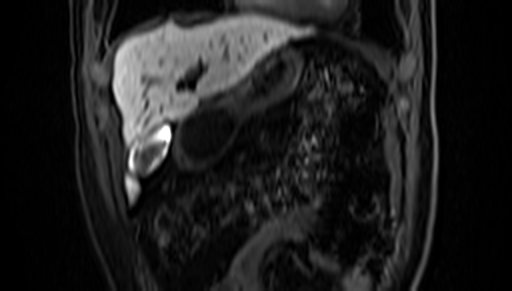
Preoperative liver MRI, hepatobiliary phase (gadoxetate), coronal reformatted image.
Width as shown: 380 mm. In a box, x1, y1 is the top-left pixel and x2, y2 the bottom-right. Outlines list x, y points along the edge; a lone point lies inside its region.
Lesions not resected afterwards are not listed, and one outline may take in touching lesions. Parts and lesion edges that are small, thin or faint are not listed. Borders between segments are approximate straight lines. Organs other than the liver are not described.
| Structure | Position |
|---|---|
| segment II | outline 245,12 312,28 315,35 287,39 251,68 208,68 206,57 218,43 214,37 220,20 |
| segment III | outline 208,69 251,69 251,71 246,72 230,88 223,88 212,96 199,96 196,92 198,82 |
| segment IV | outline 215,20 219,23 213,51 207,53 204,64 190,68 175,82 179,93 197,94 195,107 187,116 140,128 114,88 114,61 120,45 129,36 151,32 161,24 195,28 |
| segment V | outline 120,105 125,105 131,110 139,126 139,132 133,140 126,140 124,136 124,118 |
No lesion that was later resected is cut by this slice.